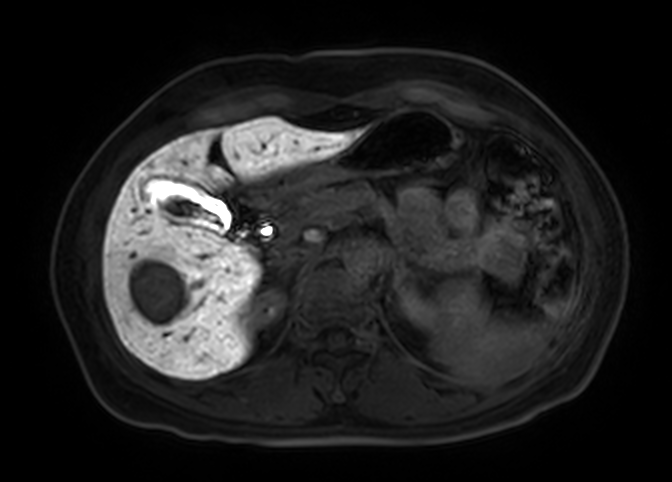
Gd-EOB-DTPA MRI, hepatobiliary phase, before liver resection, axial slice.
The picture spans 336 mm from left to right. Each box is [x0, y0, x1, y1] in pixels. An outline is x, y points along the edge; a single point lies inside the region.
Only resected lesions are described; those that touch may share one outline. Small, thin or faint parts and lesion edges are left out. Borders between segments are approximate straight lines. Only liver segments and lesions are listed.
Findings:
- S3: (252, 148)
- S4: (186, 157)
- S5: (140, 249)
- S6: (192, 328)
- Liver lesion: [128, 260, 187, 323]; in S6, extending into S5; measuring 34 mm on this slice; hypointense relative to the liver